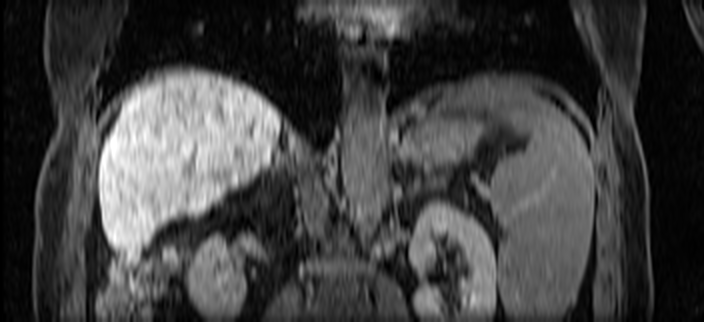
Gadoxetic acid (Gd-EOB-DTPA) enhanced liver MRI, hepatobiliary phase, coronal reformat.
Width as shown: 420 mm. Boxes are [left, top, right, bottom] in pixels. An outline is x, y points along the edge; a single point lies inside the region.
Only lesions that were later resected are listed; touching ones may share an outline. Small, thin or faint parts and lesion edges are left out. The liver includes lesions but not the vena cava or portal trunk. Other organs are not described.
The liver occupies [98, 70, 279, 251]. Spleen: [460, 81, 589, 321].
No lesion that was later resected is cut by this slice.